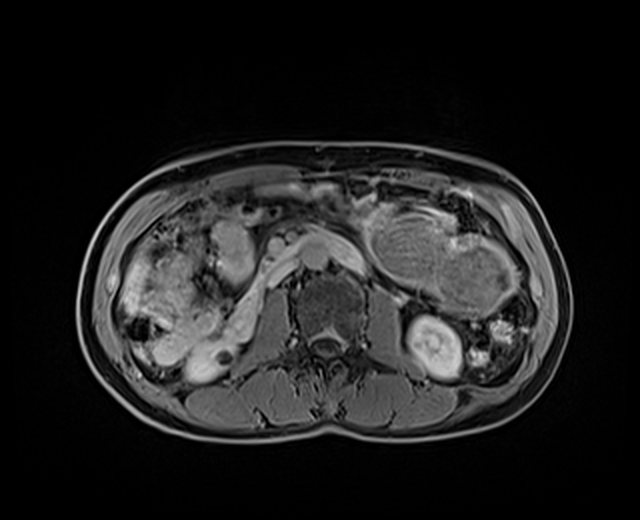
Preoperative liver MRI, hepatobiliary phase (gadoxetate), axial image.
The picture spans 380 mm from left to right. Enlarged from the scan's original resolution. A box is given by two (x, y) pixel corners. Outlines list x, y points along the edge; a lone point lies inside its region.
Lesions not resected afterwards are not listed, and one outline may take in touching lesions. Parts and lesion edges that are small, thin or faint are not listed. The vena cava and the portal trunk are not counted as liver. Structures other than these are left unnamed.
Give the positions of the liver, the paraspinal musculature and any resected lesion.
The liver occupies (122, 252)-(145, 313). The right paraspinal musculature occupies (186, 370)-(321, 427). The left paraspinal musculature occupies (330, 374)-(457, 427).